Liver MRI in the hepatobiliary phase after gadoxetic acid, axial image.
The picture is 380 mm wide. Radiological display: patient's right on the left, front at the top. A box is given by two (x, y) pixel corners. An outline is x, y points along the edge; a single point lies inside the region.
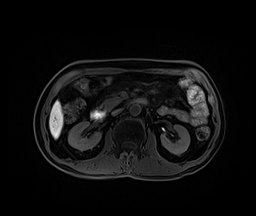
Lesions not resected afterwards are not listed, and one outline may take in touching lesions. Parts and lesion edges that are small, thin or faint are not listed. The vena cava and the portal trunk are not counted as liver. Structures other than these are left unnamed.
{"liver": "outline (56, 101) (60, 105) (60, 111) (62, 115) (62, 125) (58, 136) (54, 137) (50, 130) (50, 114) (53, 105)", "right paraspinal musculature": "outline (107, 154) (114, 155) (116, 159) (119, 159) (121, 157) (125, 158) (124, 168) (120, 172) (86, 172) (76, 168) (76, 164) (78, 163) (95, 163)", "left paraspinal musculature": "outline (133, 155) (137, 155) (138, 161) (139, 161) (140, 159) (143, 159) (145, 157) (155, 157) (164, 163) (179, 166) (180, 168) (175, 173) (172, 174) (142, 174) (141, 173) (138, 173) (135, 170) (134, 170) (132, 165) (132, 156)"}
This slice passes through no resected lesion.